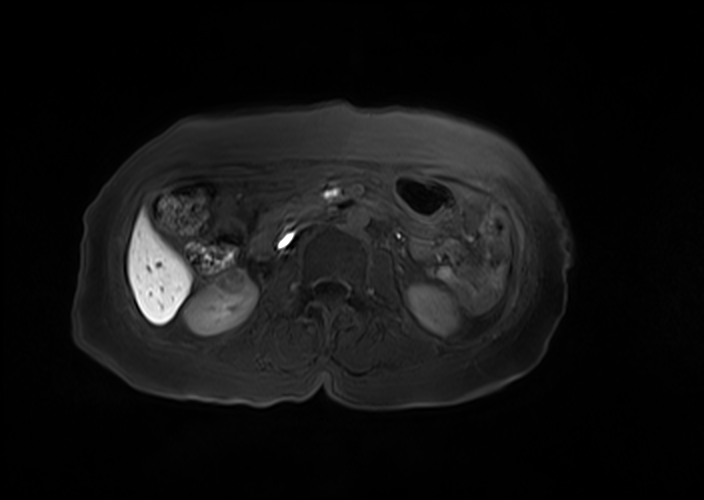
Liver MRI in the hepatobiliary phase after gadoxetic acid, axial image.
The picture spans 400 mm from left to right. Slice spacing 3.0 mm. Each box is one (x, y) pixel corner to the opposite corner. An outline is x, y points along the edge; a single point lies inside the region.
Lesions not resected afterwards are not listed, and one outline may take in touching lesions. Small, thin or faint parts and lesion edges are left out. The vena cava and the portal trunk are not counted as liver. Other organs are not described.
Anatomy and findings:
- Liver: outline 140,210 145,212 151,231 189,272 189,293 171,321 163,325 154,325 142,313 128,277 128,248
- Right paraspinal muscle group (erector spinae): (293, 350)
- Left paraspinal muscle group (erector spinae): (363, 350)
This slice passes through no resected lesion.